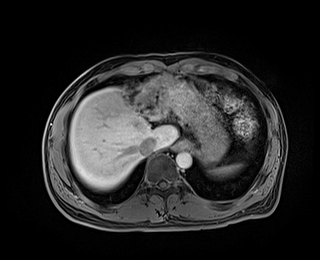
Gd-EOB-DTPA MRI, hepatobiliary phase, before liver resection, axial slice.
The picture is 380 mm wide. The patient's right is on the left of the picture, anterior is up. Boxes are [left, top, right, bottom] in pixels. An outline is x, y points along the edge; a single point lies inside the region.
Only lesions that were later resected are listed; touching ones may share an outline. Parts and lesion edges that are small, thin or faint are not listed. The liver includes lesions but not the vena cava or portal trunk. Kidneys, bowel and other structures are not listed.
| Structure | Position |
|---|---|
| liver | [69, 87, 179, 190] |
| spleen | outline 228,166 240,166 235,170 226,172 223,174 219,174 218,175 216,175 213,173 210,173 208,171 208,170 212,170 213,169 222,168 223,167 227,167 |
| lesion | [122, 94, 134, 106]; measuring 17 mm on this slice; hypointense to the surrounding liver |